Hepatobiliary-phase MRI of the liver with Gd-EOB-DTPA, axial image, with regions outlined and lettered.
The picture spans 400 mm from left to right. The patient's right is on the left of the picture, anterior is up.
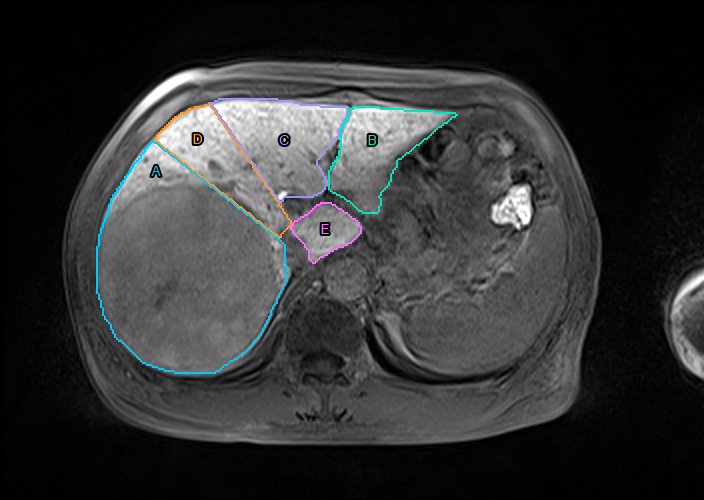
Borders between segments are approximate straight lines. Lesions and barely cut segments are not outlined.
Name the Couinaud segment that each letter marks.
A: segment 7
B: segment 3
C: segment 4
D: segment 8
E: segment 1